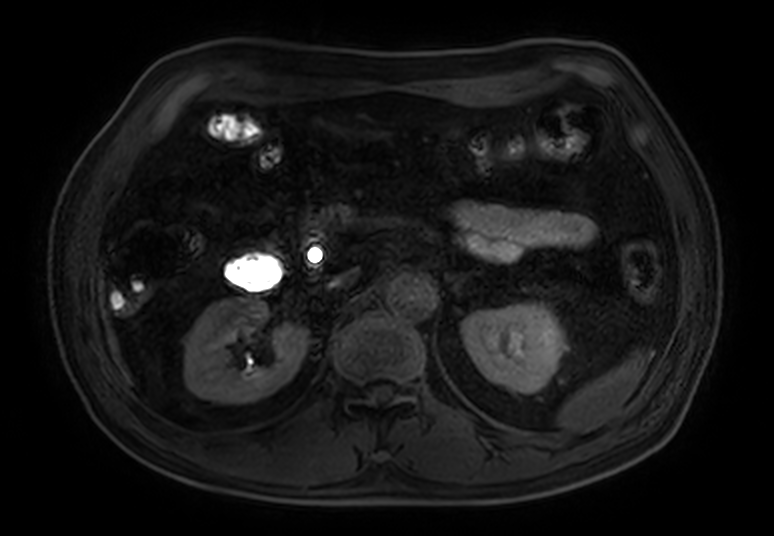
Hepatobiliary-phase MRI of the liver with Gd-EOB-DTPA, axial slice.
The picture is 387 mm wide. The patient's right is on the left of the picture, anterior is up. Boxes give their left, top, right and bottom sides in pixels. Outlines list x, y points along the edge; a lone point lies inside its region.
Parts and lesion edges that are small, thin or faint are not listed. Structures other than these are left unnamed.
Spleen: outline (636, 354) (643, 354) (647, 365) (629, 397) (617, 409) (587, 429) (570, 429) (560, 423) (560, 408) (572, 394). The right paraspinal musculature lies at left=208, top=402, right=373, bottom=481. The left paraspinal musculature lies at outline (428, 390) (469, 418) (500, 450) (531, 448) (551, 452) (547, 467) (521, 475) (461, 481) (438, 479) (404, 467) (396, 457) (390, 432) (398, 420) (413, 420) (420, 415).